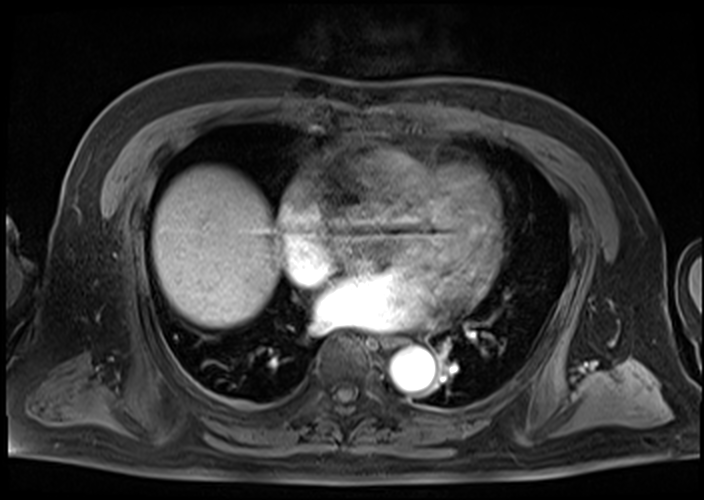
Hepatobiliary-phase MRI of the liver with Gd-EOB-DTPA, axial image.
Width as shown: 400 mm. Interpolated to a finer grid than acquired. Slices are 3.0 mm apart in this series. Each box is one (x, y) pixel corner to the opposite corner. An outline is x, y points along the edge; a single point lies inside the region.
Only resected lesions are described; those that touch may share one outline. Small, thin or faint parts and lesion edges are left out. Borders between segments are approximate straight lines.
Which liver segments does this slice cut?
Segments IV, VII and VIII.
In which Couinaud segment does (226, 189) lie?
Segment IV.